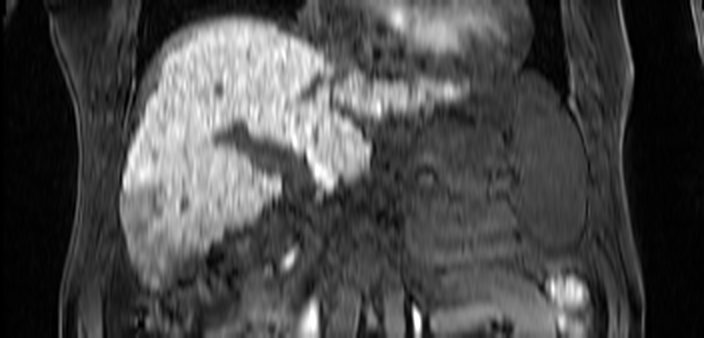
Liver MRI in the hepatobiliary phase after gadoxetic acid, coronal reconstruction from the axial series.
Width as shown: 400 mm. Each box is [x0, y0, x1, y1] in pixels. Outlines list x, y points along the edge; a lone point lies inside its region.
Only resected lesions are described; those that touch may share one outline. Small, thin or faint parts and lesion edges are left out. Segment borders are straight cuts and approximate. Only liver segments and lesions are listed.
{"Couinaud segment I": "outline 331,111 343,111 361,141 373,146 366,173 359,173 356,179 341,179 338,174 336,189 321,189 304,154 298,157 290,143 317,116 328,116", "Couinaud segment II": "outline 330,74 337,79 366,74 383,85 419,74 464,79 463,93 471,98 393,120 354,120 356,110 334,110", "Couinaud segment IV": "outline 292,37 304,37 305,48 321,48 325,54 321,61 329,70 327,93 331,110 328,115 317,115 311,125 310,117 300,107 306,91 314,83 314,75 308,59 294,46", "Couinaud segment V": "outline 132,148 257,148 245,157 257,169 281,175 279,194 267,196 269,209 263,207 254,226 225,231 207,252 191,252 162,284 141,284 128,257 120,209", "Couinaud segment VIII": "outline 205,26 280,26 307,59 313,83 299,109 309,117 309,125 288,147 128,146 144,120 146,101 158,88 162,77 158,70 164,59 191,32 202,32"}
No resected lesion lies on this slice.